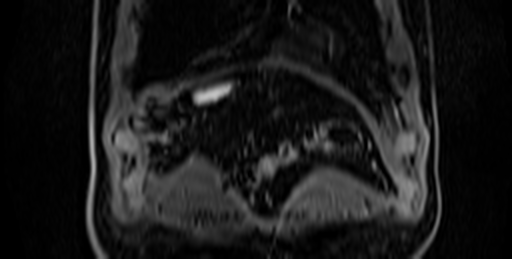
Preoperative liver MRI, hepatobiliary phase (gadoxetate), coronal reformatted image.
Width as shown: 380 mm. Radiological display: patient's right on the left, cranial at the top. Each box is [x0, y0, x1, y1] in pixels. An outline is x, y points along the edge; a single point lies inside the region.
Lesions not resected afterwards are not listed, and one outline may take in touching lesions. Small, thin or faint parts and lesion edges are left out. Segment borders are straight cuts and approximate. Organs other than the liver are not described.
{"S3": "outline 217,85 227,86 225,91 220,96 217,96 214,100 197,100 196,99 197,93 202,93 205,89 214,89"}